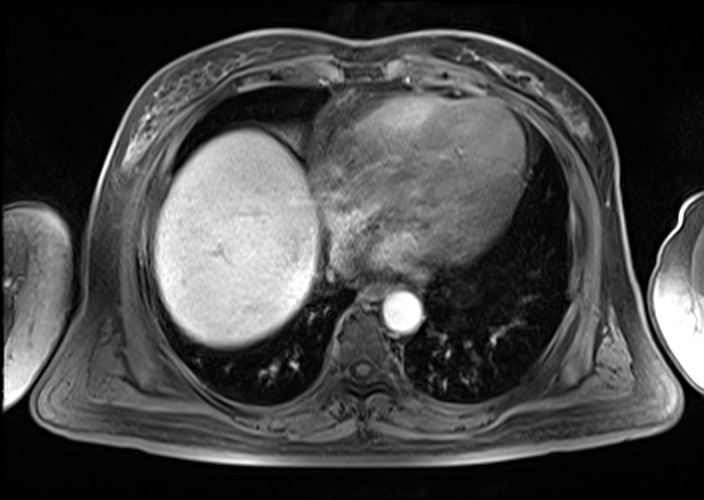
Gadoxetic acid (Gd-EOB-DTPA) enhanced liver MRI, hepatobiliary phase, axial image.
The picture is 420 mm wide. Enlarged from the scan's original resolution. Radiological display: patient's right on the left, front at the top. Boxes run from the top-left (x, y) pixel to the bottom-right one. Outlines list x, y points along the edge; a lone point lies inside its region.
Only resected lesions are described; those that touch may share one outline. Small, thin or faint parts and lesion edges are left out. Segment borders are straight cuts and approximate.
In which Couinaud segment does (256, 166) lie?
Segment 4.
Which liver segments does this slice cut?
Segments 4, 7 and 8.
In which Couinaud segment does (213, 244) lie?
Segment 8.